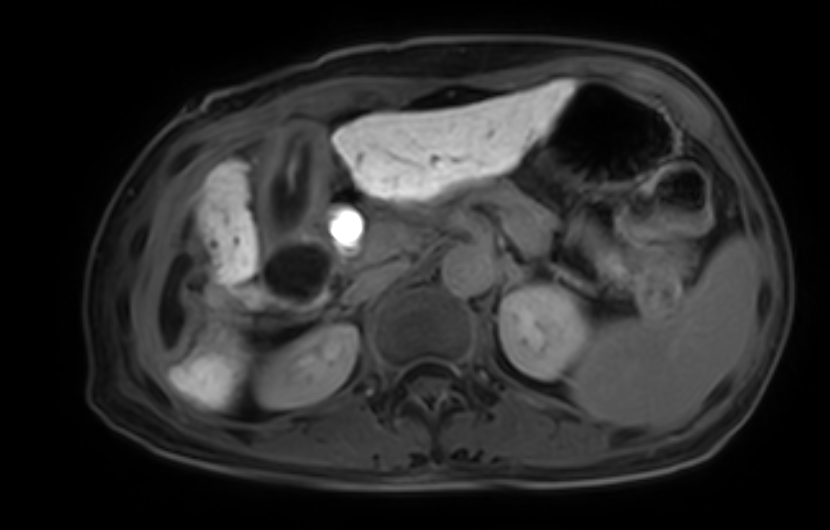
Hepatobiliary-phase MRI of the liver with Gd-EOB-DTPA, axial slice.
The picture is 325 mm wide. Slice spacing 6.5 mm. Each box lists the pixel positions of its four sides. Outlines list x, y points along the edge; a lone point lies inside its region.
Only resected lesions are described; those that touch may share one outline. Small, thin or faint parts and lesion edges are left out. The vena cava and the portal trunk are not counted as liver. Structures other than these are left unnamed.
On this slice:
- Liver: left=156, top=162, right=255, bottom=406 and left=333, top=80, right=572, bottom=198
- Spleen: outline (740, 238) (754, 267) (756, 309) (747, 346) (729, 371) (683, 414) (660, 423) (630, 425) (591, 414) (576, 398) (572, 380) (607, 326) (675, 322) (711, 256) (727, 240)
- Right paraspinal muscle group (erector spinae): left=252, top=412, right=428, bottom=469
- Left paraspinal muscle group (erector spinae): left=447, top=404, right=606, bottom=463
- Focal liver lesion: left=156, top=182, right=251, bottom=366; measuring 73 mm on this slice; hypointense relative to the liver